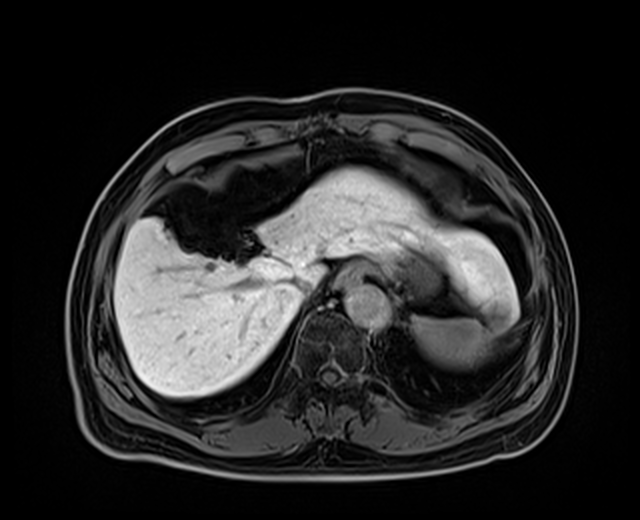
Hepatobiliary-phase MRI of the liver with Gd-EOB-DTPA, axial image.
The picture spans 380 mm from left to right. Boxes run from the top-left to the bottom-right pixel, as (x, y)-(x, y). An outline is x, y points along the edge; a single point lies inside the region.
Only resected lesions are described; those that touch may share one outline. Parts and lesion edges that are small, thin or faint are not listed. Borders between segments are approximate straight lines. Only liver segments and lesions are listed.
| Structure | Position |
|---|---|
| segment I | outline (312, 262) (321, 262) (325, 266) (325, 273) (323, 274) (323, 277) (315, 285) (308, 283) (305, 279) (302, 279) (298, 275) (298, 270) (305, 268) |
| segment II | outline (350, 168) (365, 170) (405, 190) (436, 228) (473, 232) (485, 238) (511, 276) (519, 306) (517, 319) (512, 321) (510, 308) (497, 301) (474, 299) (437, 251) (410, 247) (391, 263) (373, 253) (320, 257) (308, 190) (330, 174) |
| segment IV | outline (306, 192) (321, 259) (296, 271) (268, 253) (258, 228) (289, 210) |
| segment VII | outline (286, 282) (301, 294) (293, 317) (265, 357) (233, 383) (205, 395) (166, 395) (144, 383) (132, 367) (122, 341) (118, 316) |
| segment VIII | outline (144, 218) (159, 220) (163, 229) (188, 254) (199, 254) (236, 266) (243, 266) (260, 256) (273, 256) (297, 273) (285, 283) (116, 315) (114, 286) (124, 242) (132, 226) |
This slice passes through no resected lesion.